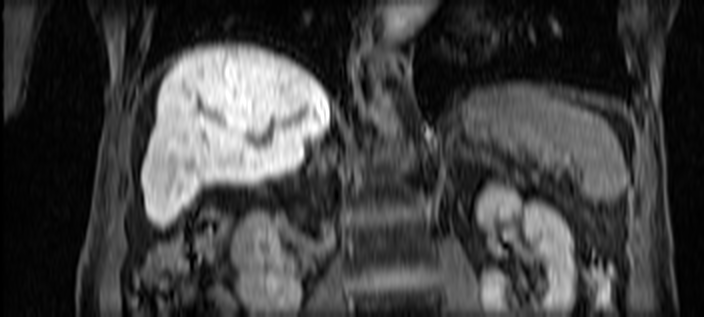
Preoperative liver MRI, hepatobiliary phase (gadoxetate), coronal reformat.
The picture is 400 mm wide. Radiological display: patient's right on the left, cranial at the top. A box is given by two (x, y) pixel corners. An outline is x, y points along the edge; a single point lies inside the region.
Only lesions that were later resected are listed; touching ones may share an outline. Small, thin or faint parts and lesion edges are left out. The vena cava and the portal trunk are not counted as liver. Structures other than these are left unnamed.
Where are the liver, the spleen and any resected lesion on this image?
The liver lies at outline (207, 42) (252, 42) (255, 48) (267, 48) (269, 53) (280, 53) (296, 63) (321, 85) (329, 120) (316, 136) (305, 138) (303, 157) (294, 168) (269, 173) (252, 184) (233, 184) (230, 179) (201, 184) (177, 215) (161, 226) (148, 215) (142, 188) (158, 96) (178, 59) (194, 48) (204, 48). The spleen occupies outline (493, 90) (536, 90) (548, 100) (562, 100) (565, 106) (588, 111) (605, 122) (621, 154) (621, 188) (613, 199) (593, 200) (584, 188) (580, 170) (564, 152) (509, 147) (506, 142) (483, 136) (476, 125) (476, 101).
This slice passes through no resected lesion.